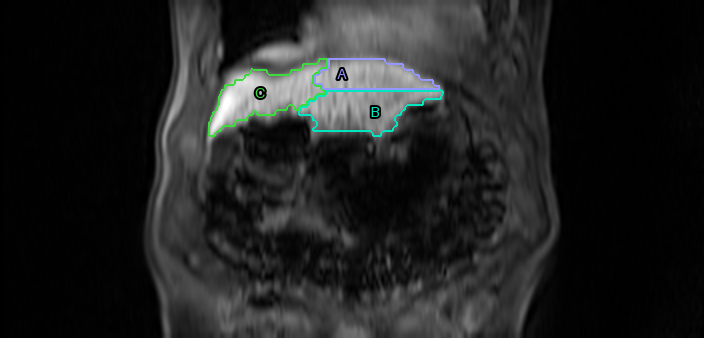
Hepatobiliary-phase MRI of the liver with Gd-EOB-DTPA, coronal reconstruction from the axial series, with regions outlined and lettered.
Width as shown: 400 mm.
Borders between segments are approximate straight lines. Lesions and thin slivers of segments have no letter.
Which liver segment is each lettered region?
A: Couinaud segment II
B: Couinaud segment III
C: Couinaud segment IV